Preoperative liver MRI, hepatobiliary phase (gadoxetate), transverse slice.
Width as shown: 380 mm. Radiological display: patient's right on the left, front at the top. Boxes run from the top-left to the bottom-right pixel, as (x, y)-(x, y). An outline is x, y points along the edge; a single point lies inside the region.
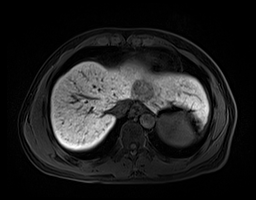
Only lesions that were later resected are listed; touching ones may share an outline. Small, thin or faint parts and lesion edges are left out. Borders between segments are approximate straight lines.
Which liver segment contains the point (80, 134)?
S7.
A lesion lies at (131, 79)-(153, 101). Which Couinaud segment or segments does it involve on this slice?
S2.
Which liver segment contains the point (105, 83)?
S4.
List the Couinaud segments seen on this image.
S2, S4, S7 and S8.
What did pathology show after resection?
Hepatocellular carcinoma.